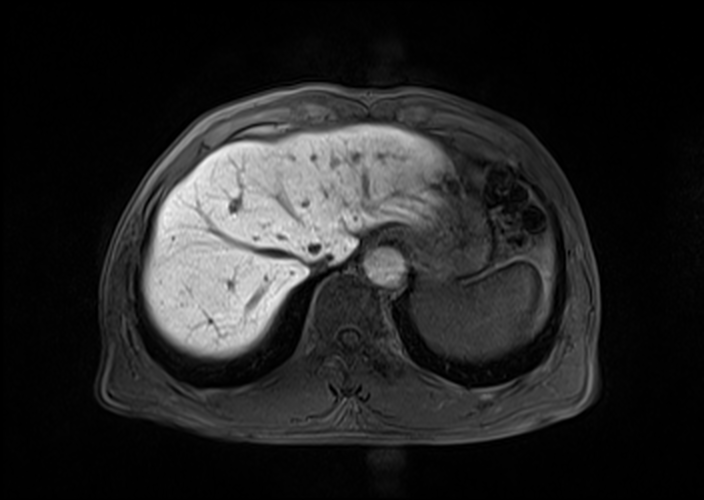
Preoperative liver MRI, hepatobiliary phase (gadoxetate), axial slice.
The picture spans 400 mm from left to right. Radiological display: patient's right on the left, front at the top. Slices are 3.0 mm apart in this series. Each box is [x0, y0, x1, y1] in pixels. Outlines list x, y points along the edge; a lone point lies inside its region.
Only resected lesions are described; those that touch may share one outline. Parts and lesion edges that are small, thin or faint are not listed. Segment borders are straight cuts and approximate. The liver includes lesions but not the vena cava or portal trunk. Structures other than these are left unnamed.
{"liver": "[142, 124, 445, 355]", "spleen": "[420, 268, 533, 351]"}
This slice passes through no resected lesion.